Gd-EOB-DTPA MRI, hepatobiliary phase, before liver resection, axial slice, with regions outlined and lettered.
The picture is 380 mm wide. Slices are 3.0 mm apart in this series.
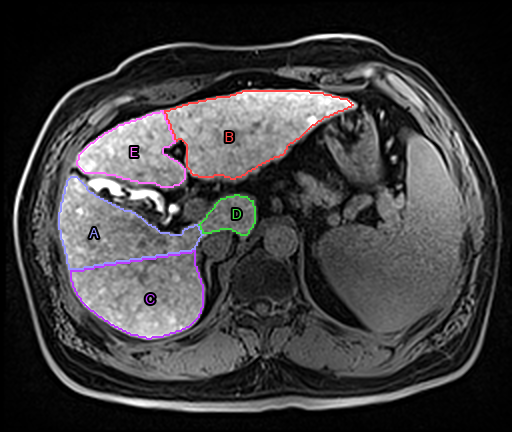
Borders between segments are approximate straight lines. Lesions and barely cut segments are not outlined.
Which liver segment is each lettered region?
A: S5
B: S3
C: S6
D: S1
E: S4